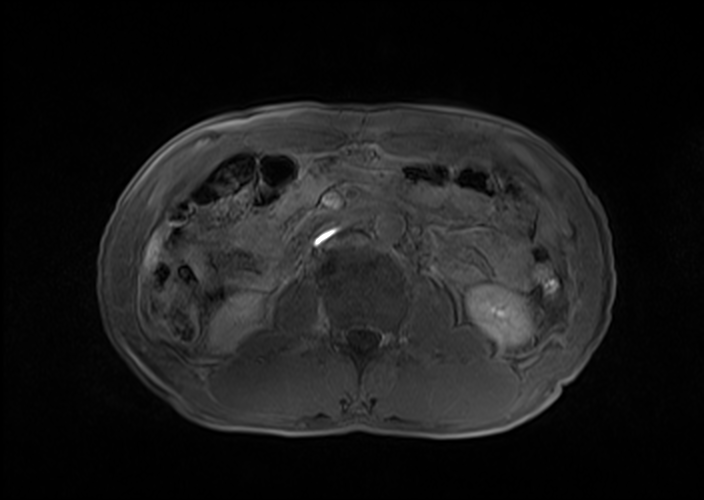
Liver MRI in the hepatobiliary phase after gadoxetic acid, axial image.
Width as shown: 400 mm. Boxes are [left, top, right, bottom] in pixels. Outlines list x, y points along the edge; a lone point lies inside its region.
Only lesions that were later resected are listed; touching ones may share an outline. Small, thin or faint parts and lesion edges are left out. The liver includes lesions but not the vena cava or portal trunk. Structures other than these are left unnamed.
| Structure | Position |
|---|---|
| liver | outline 152,232 161,234 161,245 159,246 159,253 157,254 157,263 155,264 155,267 148,267 147,265 144,265 144,250 148,245 148,240 150,239 |
| right paraspinal muscle group (erector spinae) | outline 326,356 343,358 351,370 351,389 337,402 337,421 323,413 242,413 220,405 206,391 206,378 212,370 255,364 264,358 305,358 321,362 |
| left paraspinal muscle group (erector spinae) | outline 376,362 389,362 394,368 422,362 501,362 511,374 513,403 499,417 481,423 428,423 391,415 372,421 376,400 362,391 362,376 |
No resected lesion lies on this slice.